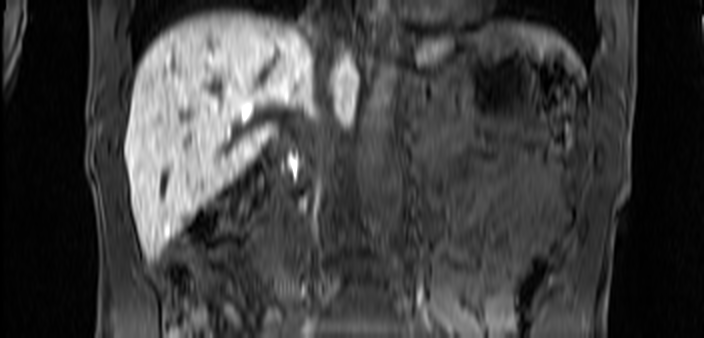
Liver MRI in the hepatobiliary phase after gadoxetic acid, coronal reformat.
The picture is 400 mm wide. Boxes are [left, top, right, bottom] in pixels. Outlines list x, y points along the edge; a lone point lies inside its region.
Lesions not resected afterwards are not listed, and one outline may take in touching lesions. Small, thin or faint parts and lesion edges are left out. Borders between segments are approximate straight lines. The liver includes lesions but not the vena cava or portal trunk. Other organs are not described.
The liver occupies [124, 11, 319, 263] and [326, 48, 359, 131] and [414, 42, 453, 62].
This slice passes through no resected lesion.